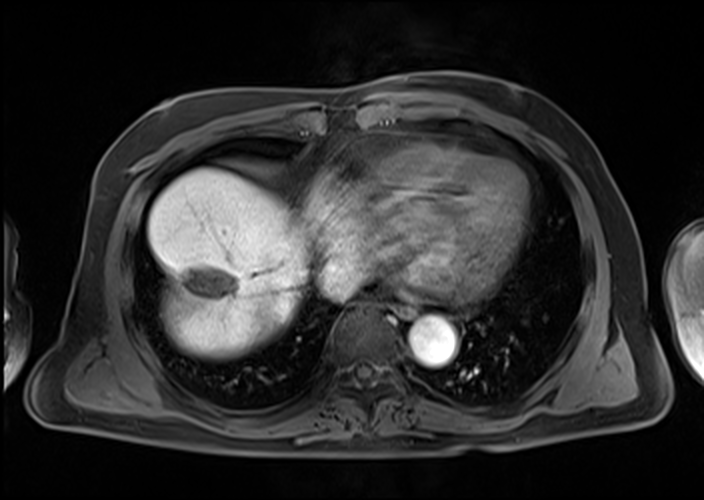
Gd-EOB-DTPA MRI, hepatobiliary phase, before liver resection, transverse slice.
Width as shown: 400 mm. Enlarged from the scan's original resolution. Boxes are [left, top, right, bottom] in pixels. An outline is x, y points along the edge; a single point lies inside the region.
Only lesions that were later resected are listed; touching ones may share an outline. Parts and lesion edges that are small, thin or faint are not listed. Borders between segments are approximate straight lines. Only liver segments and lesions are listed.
Segment IV: [150, 170, 291, 261]. Segment VII is seen at [166, 292, 297, 353]. Segment VIII: outline 158,256 289,262 299,281 289,293 176,301 170,295 172,286 176,285 174,278.